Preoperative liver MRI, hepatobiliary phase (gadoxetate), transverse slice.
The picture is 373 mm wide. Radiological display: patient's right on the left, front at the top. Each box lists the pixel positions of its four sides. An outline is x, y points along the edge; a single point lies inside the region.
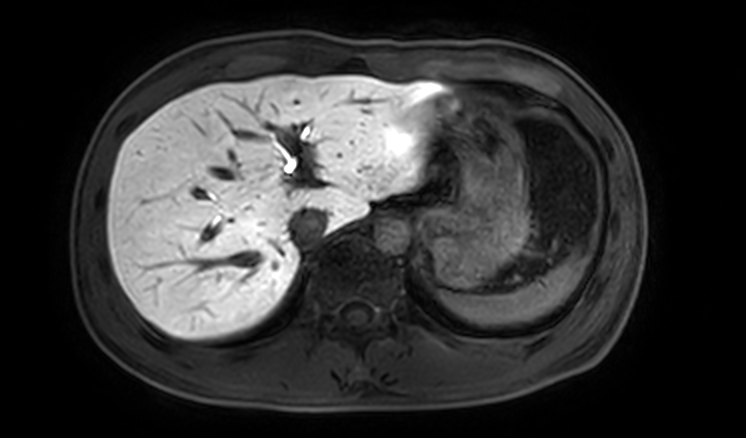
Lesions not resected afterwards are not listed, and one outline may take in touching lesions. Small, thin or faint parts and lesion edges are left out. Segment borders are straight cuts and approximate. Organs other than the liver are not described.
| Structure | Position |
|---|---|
| segment I (caudate lobe) | outline (306, 186) (341, 186) (363, 194) (369, 198) (369, 215) (359, 221) (340, 225) (322, 237) (328, 225) (328, 216) (315, 207) (298, 209) (292, 199) (298, 188) |
| segment III (left lateral section, inferior) | outline (338, 74) (390, 82) (435, 80) (451, 90) (423, 106) (419, 118) (423, 169) (411, 193) (374, 203) (347, 187) (326, 185) (314, 173) (310, 130) (302, 125) (298, 105) (298, 80) |
| segment IV (left medial section) | outline (276, 78) (297, 78) (301, 125) (277, 134) (279, 145) (289, 156) (287, 181) (295, 188) (293, 203) (160, 111) (174, 100) (218, 82) |
| segment VII (right posterior section, superior) | outline (294, 248) (299, 248) (299, 263) (293, 285) (283, 292) (261, 325) (237, 335) (198, 339) (189, 333) (162, 331) (136, 309) (120, 283) (122, 276) |
| segment VIII (right anterior section, superior) | outline (158, 110) (250, 176) (285, 196) (299, 210) (289, 222) (289, 235) (297, 247) (120, 277) (110, 243) (112, 182) (128, 136) |
No resected lesion lies on this slice.